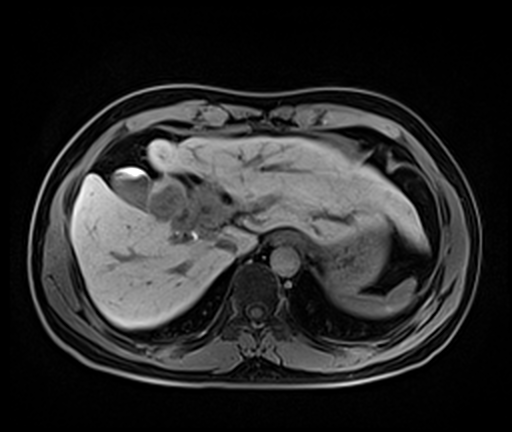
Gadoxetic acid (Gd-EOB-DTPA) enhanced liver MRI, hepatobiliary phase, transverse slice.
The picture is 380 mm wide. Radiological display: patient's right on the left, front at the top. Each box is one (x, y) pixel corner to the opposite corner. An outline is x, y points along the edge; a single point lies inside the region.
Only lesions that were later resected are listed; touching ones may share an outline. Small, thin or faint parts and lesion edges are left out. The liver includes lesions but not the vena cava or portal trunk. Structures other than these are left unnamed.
{"liver": "outline 264,134 315,138 383,172 415,208 429,251 389,219 339,243 272,227 256,233 257,247 241,257 231,239 218,239 220,252 233,252 231,265 173,319 149,329 106,319 72,249 72,210 84,174 97,174 145,212 144,186 160,175 148,161 150,140", "spleen": "outline 410,276 415,276 411,297 407,305 393,315 366,315 352,311 338,303 334,297 334,294 367,294 383,298", "hepatic lesion": "outline 168,182 175,182 183,190 184,198 191,198 199,204 199,219 195,227 189,231 170,231 169,219 160,221 152,217 148,211 148,198 152,192; longest diameter 41 mm here; hypointense relative to the liver"}